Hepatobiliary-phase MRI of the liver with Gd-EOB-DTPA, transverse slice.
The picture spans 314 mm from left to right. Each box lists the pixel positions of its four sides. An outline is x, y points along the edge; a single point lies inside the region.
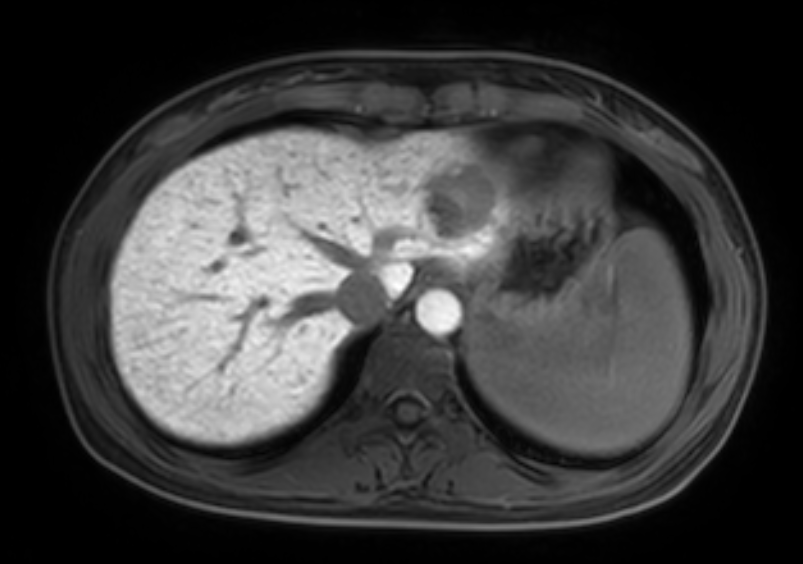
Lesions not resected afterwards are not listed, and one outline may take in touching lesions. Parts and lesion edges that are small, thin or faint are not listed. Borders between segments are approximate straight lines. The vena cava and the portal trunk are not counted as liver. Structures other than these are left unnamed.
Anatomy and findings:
- Liver: outline (285, 129) (365, 145) (418, 132) (461, 135) (503, 191) (508, 217) (495, 249) (465, 265) (440, 256) (412, 261) (396, 296) (377, 276) (375, 258) (341, 255) (345, 277) (304, 303) (348, 323) (315, 403) (239, 441) (190, 438) (154, 419) (119, 369) (114, 267) (141, 207) (170, 175) (219, 148)
- Spleen: outline (635, 232) (652, 232) (663, 241) (685, 289) (687, 363) (677, 408) (655, 431) (610, 449) (570, 449) (517, 426) (482, 398) (471, 376) (472, 356) (534, 347) (566, 323) (604, 308) (616, 294) (618, 251)
- Lesion: outline (443, 160) (472, 163) (493, 175) (499, 188) (496, 211) (488, 223) (456, 239) (445, 239) (431, 227) (423, 199) (426, 173); located in segment II; longest diameter 32 mm here; darker than the surrounding parenchyma